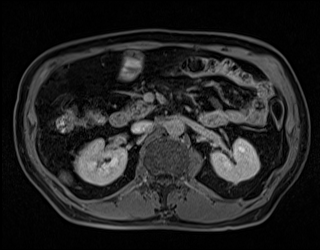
Gd-EOB-DTPA MRI, hepatobiliary phase, before liver resection, axial image.
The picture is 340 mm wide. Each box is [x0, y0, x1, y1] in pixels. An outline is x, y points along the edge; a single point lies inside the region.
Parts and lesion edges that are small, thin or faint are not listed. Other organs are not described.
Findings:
- Right back muscle group (paraspinal): [86, 191, 159, 217]
- Left back muscle group (paraspinal): [167, 190, 241, 221]